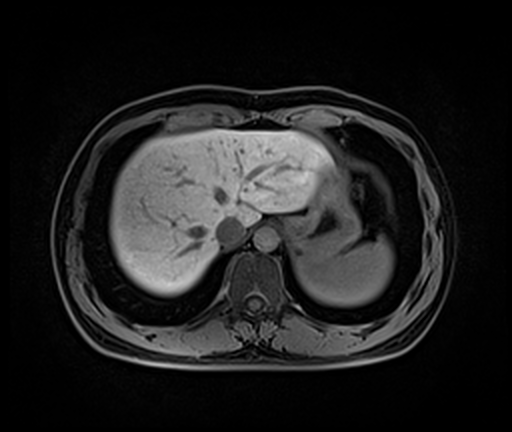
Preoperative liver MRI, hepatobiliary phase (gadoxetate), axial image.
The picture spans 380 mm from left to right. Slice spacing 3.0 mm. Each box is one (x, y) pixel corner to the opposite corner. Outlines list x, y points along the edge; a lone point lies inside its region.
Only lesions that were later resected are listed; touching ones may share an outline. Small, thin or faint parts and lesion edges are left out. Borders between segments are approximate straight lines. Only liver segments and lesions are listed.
S1: outline 238,202 243,202 255,208 261,214 261,217 247,227 242,225 235,217 228,215 230,206. S2: (236, 130) to (331, 213). S4 is seen at outline 204,130 235,130 241,201 230,205 229,209 174,139 176,136. S7 is seen at (112, 228) to (217, 293). S8 lies at outline 154,138 173,138 225,204 227,215 217,224 215,231 173,227 112,227 112,202 118,176 140,146.
No lesion that was later resected is cut by this slice.